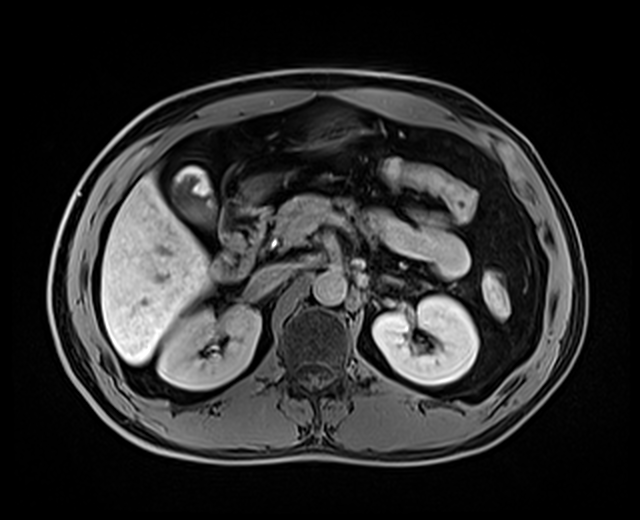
Liver MRI in the hepatobiliary phase after gadoxetic acid, axial slice.
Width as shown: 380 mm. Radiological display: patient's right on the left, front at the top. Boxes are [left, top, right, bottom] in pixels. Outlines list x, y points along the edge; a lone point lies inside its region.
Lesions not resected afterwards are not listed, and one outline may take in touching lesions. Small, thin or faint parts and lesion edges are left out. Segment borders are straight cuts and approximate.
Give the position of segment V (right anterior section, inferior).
Outline 144,176 153,178 167,209 205,254 207,285 195,297 102,311 102,262 106,242 118,210.
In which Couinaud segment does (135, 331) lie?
Segment VI (right posterior section, inferior).
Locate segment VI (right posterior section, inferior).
Outline 186,298 193,299 169,322 143,361 132,363 122,357 106,329 102,312.
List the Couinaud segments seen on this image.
Segments V and VI.